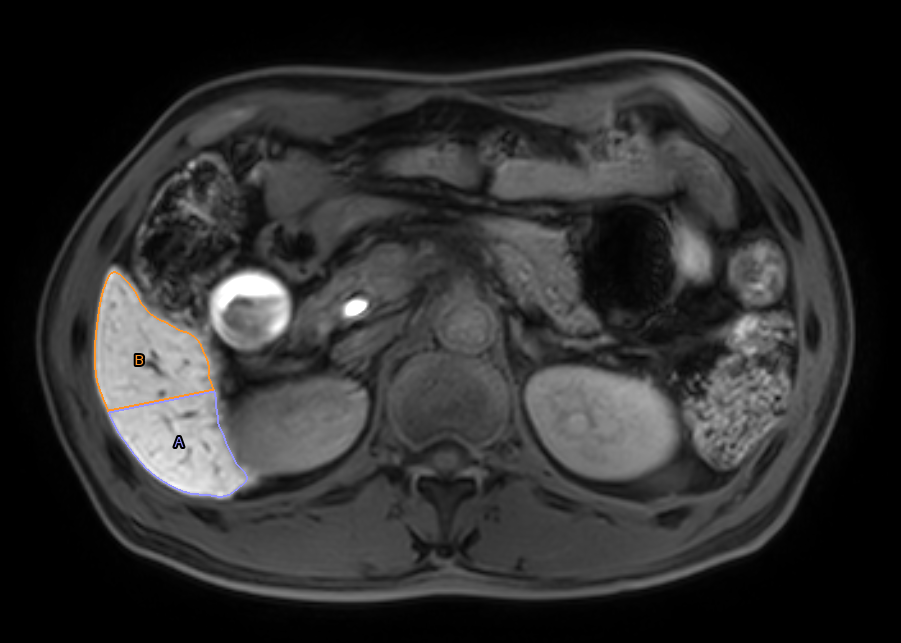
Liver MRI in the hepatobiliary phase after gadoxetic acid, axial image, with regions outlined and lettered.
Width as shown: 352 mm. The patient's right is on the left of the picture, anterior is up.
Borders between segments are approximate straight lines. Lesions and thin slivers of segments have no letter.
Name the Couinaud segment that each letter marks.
A: segment VI (right posterior section, inferior)
B: segment V (right anterior section, inferior)